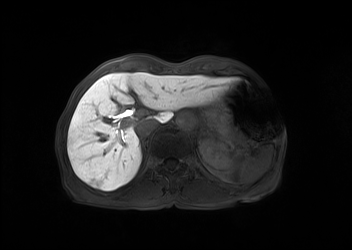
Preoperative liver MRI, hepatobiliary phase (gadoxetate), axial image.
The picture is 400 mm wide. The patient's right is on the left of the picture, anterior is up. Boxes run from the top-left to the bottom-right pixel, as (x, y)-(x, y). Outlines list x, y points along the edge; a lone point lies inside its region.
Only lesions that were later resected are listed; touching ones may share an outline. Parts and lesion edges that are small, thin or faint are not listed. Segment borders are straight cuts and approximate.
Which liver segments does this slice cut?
Segments 1, 3, 4, 7 and 8.
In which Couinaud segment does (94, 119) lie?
Segment 8.
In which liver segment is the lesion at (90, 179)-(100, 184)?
Segment 7.
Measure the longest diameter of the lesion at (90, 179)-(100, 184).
About 13 mm.